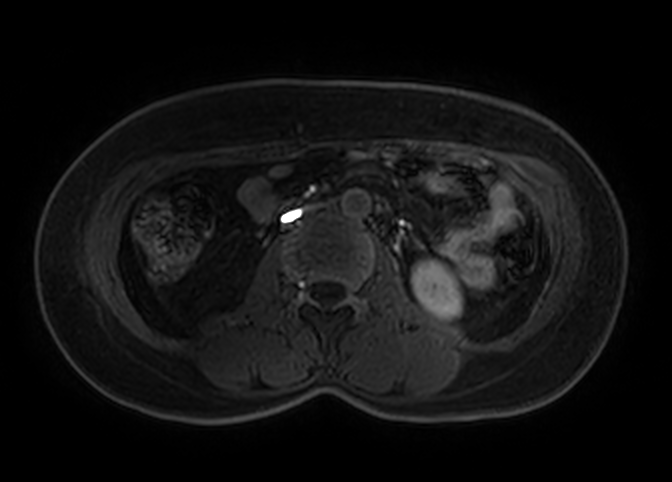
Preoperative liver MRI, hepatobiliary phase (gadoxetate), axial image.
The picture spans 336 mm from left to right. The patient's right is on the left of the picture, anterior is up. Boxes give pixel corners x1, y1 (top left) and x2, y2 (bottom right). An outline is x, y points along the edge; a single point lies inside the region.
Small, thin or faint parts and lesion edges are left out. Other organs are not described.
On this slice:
- Right paraspinal muscle group: outline 254,322 269,326 286,346 305,326 325,361 314,357 303,377 283,383 270,383 264,377 262,364 252,363 247,368 247,381 237,384 239,395 220,389 194,363 194,350 224,330
- Left paraspinal muscle group: outline 370,328 398,332 427,330 441,336 461,360 455,377 423,395 406,395 403,381 389,393 372,393 352,383 342,361 344,338 350,330 357,330 361,336